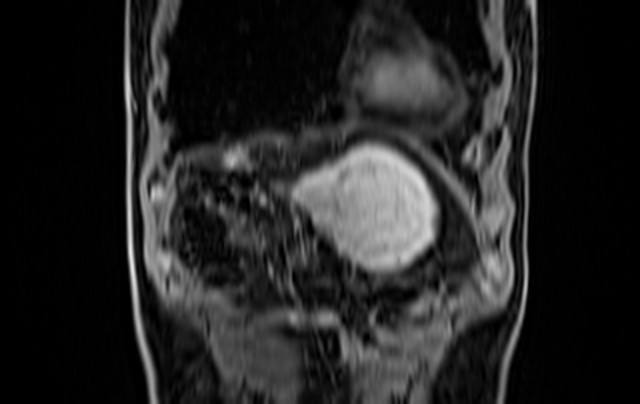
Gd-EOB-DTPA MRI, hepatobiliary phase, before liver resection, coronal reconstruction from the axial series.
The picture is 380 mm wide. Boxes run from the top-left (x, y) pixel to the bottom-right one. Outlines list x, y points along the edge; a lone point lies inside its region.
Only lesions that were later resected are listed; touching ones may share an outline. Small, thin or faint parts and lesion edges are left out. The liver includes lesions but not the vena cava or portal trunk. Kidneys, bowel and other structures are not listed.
Liver: outline 363,141 382,141 393,152 401,152 411,167 419,167 441,203 441,236 431,243 433,251 420,257 414,267 402,267 394,277 365,272 342,246 332,246 330,236 316,236 306,215 308,208 290,200 289,182 296,182 310,167 334,167 336,157. Liver lesion: outline 340,167 351,167 353,175 352,176 339,176 338,173 340,170, 10 mm across on this slice.